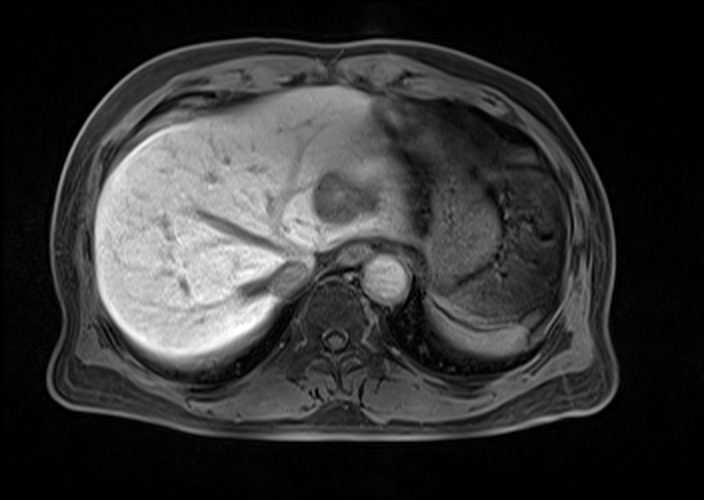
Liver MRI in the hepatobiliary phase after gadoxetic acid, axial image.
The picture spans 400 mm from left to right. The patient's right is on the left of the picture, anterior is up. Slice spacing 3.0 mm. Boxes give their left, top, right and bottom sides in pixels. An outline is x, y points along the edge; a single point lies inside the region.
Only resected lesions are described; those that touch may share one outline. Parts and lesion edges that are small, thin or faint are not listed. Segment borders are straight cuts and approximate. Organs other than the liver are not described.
Segment 2 occupies outline (324, 88) (351, 92) (367, 100) (371, 123) (385, 149) (401, 168) (407, 203) (399, 227) (391, 233) (356, 235) (327, 251) (296, 251) (258, 183) (228, 118) (276, 96). Segment 4: outline (198, 116) (227, 116) (227, 123) (291, 247) (278, 247) (118, 167) (120, 160) (144, 138) (168, 124) (189, 122). Segment 7: outline (230, 288) (243, 290) (246, 298) (273, 294) (277, 296) (277, 305) (263, 325) (231, 347) (181, 363) (156, 359) (132, 343) (108, 311) (120, 306) (141, 306). Segment 8: outline (112, 168) (121, 168) (154, 188) (283, 248) (285, 263) (269, 279) (245, 289) (230, 287) (106, 309) (96, 293) (94, 281) (94, 216) (100, 192). The lesion is seen at outline (328, 170) (335, 170) (373, 190) (379, 196) (379, 211) (362, 213) (349, 223) (322, 223) (312, 209) (312, 190) (316, 180), lying in segment 2, 40 mm across on this slice, hypointense to the surrounding liver.